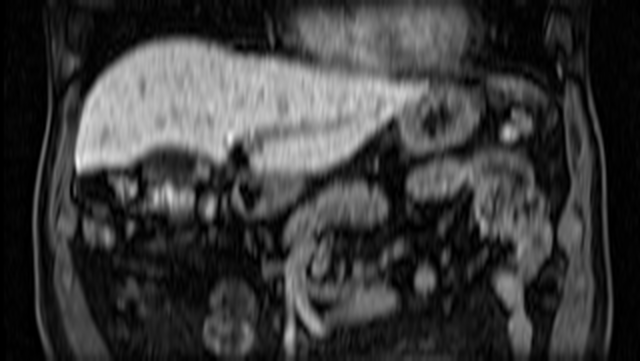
Liver MRI in the hepatobiliary phase after gadoxetic acid, coronal reformat.
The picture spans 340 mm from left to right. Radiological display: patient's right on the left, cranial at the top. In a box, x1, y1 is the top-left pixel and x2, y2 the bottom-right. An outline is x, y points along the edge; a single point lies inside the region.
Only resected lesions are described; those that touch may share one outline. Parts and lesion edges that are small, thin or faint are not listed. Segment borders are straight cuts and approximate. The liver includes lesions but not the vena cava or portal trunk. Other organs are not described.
The liver is seen at x1=72 y1=39 x2=427 y2=174.
This slice passes through no resected lesion.